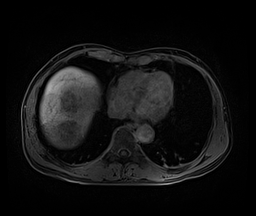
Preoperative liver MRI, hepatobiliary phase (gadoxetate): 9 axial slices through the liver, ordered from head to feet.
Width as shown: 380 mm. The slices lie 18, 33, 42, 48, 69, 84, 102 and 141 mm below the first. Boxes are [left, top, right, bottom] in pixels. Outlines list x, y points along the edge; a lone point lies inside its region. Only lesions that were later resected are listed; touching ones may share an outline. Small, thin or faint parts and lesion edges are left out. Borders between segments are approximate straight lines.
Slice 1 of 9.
Cuts Couinaud segments VII and VIII. Liver lesion at [42, 121, 82, 147] and [60, 84, 98, 117], lying in Couinaud segments VII and VIII, 61 mm across on this slice (largest piece), hypointense relative to the liver.
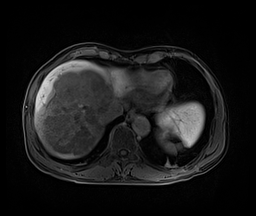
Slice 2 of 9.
Cuts the liver. Liver lesion at [41, 71, 115, 154], 133 mm across on this slice, hypointense to the surrounding liver.
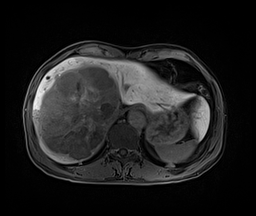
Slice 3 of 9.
Cuts the liver. Liver lesion at [39, 65, 118, 159], 146 mm across on this slice, darker than the surrounding parenchyma.
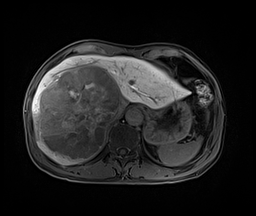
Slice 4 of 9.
Cuts the liver. Liver lesion at [40, 64, 120, 161], longest diameter 150 mm here, darker than the surrounding parenchyma.
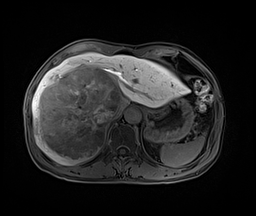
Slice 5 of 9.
Cuts the liver. Liver lesion at [40, 65, 121, 160], measuring 146 mm on this slice, hypointense relative to the liver.
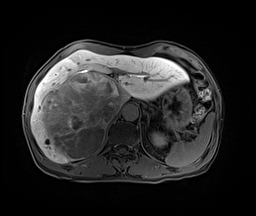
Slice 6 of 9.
Cuts the liver. Liver lesion at [46, 72, 120, 159], 138 mm across on this slice, darker than the surrounding parenchyma.
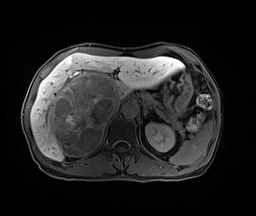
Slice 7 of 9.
Cuts the liver. Liver lesion at [52, 72, 118, 156], 132 mm across on this slice, hypointense relative to the liver.
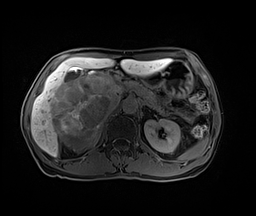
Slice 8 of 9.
Cuts the liver. Liver lesion at [51, 76, 121, 150], measuring 120 mm on this slice, hypointense relative to the liver.
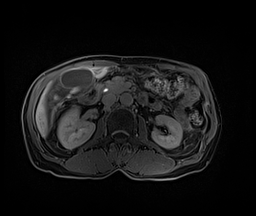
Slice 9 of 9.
Cuts the liver.
Overall: liver lesion, up to 150 mm across; later resected.